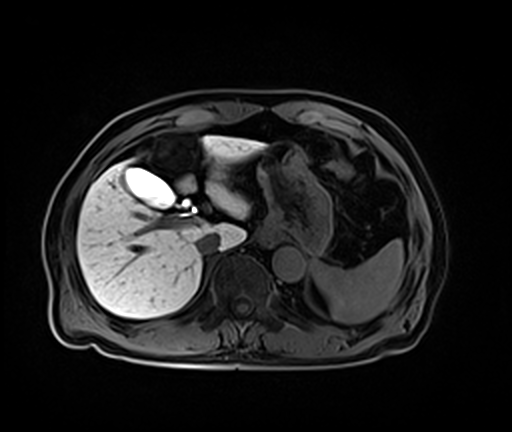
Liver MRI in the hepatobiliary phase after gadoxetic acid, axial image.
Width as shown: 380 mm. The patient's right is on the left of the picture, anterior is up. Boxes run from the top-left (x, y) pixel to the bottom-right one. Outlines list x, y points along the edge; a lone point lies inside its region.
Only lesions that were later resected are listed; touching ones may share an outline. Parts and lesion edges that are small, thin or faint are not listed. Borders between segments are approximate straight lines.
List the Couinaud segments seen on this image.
Segments I, III, V and VI.
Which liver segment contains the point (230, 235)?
Segment I.
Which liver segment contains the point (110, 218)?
Segment V.
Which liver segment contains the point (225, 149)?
Segment III.